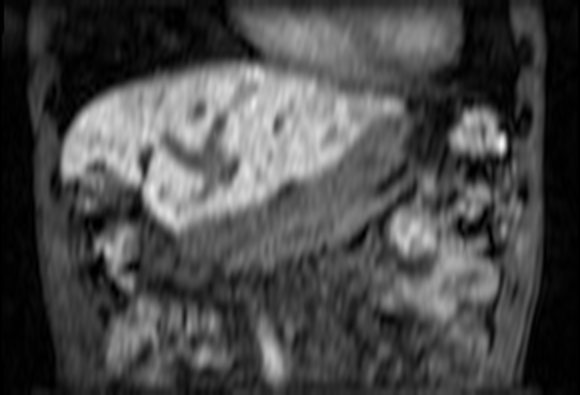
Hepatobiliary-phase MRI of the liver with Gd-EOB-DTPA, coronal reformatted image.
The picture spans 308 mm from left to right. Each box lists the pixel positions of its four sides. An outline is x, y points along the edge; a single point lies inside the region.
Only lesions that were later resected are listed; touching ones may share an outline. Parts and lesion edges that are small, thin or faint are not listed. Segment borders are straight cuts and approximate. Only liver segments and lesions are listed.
{"Couinaud segment II": "(256, 105)", "Couinaud segment III": "(181, 185)", "Couinaud segment IV": "(113, 131)"}
No resected lesion lies on this slice.